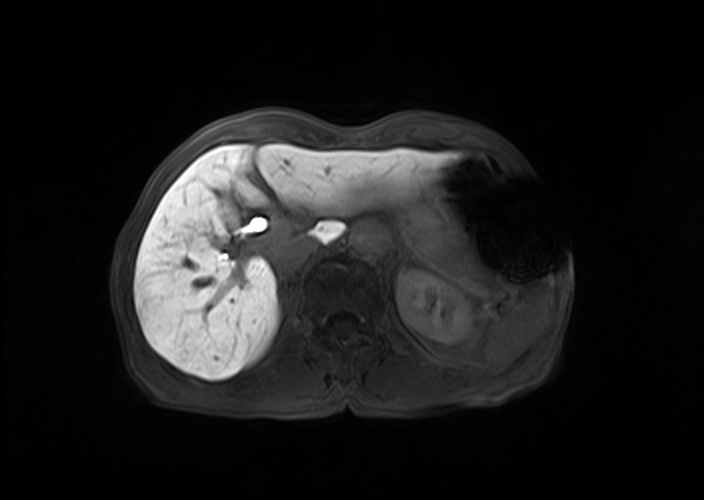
Liver MRI in the hepatobiliary phase after gadoxetic acid, axial slice.
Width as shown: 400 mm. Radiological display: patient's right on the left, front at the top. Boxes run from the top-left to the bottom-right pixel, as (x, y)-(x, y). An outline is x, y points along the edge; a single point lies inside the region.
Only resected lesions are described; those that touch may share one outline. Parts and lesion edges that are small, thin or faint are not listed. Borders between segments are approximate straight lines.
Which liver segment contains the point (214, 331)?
Segment VI.
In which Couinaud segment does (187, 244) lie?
Segment V.
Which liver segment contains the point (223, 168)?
Segment IV.
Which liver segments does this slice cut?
Segments I, III, IV, V and VI.